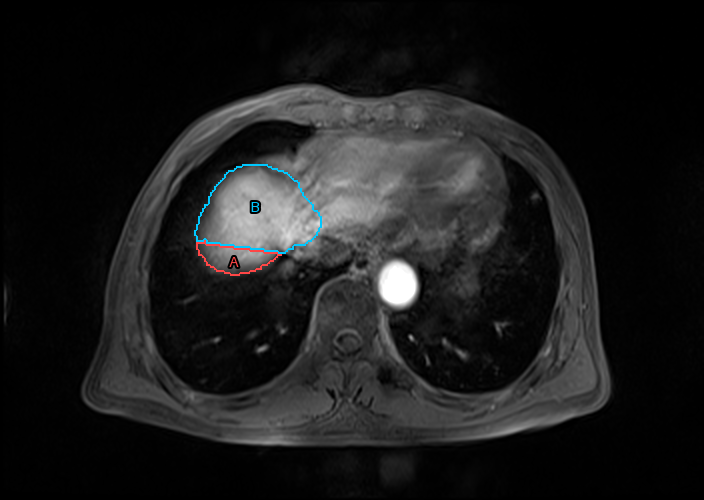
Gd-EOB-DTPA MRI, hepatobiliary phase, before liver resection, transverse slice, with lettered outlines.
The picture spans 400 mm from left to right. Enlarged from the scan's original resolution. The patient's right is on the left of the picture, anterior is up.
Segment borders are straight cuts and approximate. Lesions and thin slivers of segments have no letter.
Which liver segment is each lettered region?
A: segment VII (right posterior section, superior)
B: segment VIII (right anterior section, superior)